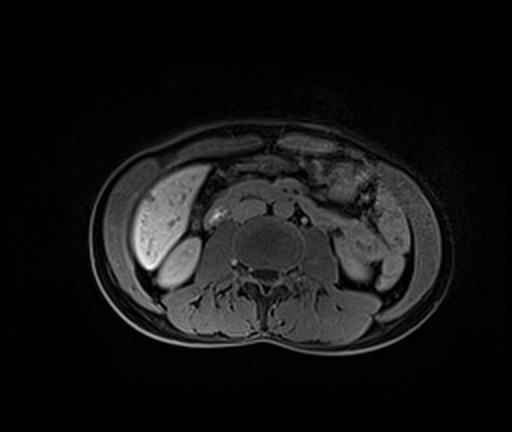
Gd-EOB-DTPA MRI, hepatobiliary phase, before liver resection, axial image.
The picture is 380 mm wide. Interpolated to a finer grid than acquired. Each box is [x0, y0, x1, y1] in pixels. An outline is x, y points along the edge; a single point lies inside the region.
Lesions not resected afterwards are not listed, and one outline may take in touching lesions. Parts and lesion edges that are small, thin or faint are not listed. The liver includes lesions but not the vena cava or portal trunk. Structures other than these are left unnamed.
The liver lies at outline 194,166 203,166 205,175 189,204 185,227 161,259 153,267 146,267 138,259 134,245 134,228 140,206 152,195 152,190 160,182. The right back muscle group (paraspinal) is seen at outline 208,292 213,294 214,300 223,300 227,292 230,304 238,296 253,302 257,331 250,331 247,335 226,335 223,331 200,333 184,331 170,321 168,310 172,306 187,304 197,308. Left back muscle group (paraspinal): outline 308,296 313,298 316,306 322,298 335,304 340,314 344,310 365,314 369,323 357,337 345,343 304,341 276,333 272,329 272,320 278,317 280,308 292,300 305,302.